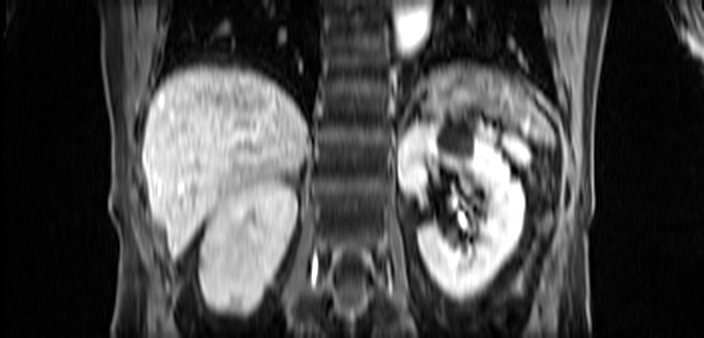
Preoperative liver MRI, hepatobiliary phase (gadoxetate), coronal reformatted image.
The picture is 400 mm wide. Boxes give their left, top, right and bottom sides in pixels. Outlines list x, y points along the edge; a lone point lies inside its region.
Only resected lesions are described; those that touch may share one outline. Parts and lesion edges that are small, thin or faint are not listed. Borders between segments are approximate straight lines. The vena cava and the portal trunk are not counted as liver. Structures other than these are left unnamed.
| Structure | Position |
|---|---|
| liver | left=144, top=63, right=305, bottom=252 |
| spleen | outline (507, 95) (526, 95) (533, 101) (535, 109) (542, 111) (545, 120) (555, 128) (555, 135) (550, 142) (534, 141) (536, 133) (526, 130) (530, 122) (524, 115) (512, 114) |
No resected lesion lies on this slice.